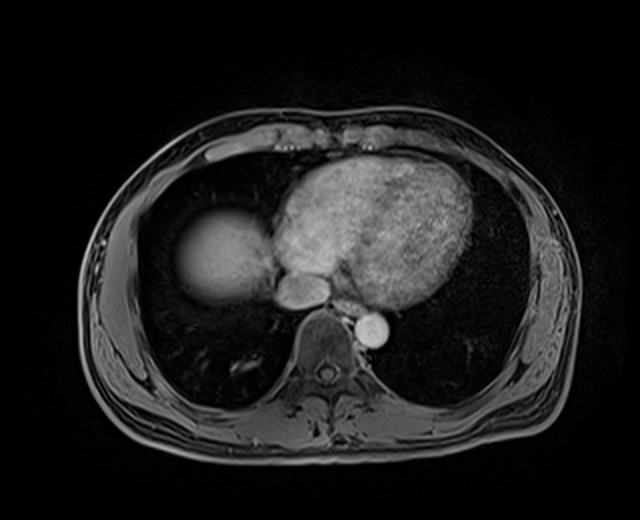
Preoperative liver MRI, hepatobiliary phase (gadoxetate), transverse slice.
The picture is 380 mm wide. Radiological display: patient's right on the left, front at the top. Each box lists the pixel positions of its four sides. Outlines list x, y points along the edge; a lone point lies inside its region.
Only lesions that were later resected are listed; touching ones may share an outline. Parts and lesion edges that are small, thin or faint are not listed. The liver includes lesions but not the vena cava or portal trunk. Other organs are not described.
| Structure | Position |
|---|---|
| liver | left=182, top=212, right=261, bottom=295 |
This slice passes through no resected lesion.